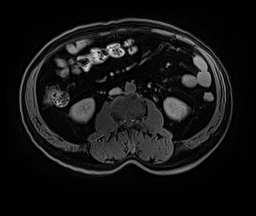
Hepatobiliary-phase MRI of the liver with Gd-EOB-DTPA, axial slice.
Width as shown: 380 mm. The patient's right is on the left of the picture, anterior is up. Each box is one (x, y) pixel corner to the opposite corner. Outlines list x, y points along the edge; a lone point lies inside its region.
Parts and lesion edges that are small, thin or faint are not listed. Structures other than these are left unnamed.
{"right back muscle group (paraspinal)": "outline 121,135 125,137 126,141 122,143 125,154 122,155 120,159 106,158 100,161 91,154 91,148 98,143 102,144 106,137 107,142 113,137 118,141", "left back muscle group (paraspinal)": "outline 140,132 143,138 156,136 157,141 161,138 171,140 173,150 168,158 161,163 156,162 154,155 150,156 148,160 140,159 141,149 137,148 135,143"}